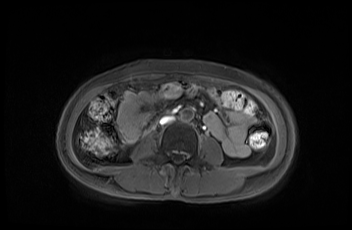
Hepatobiliary-phase MRI of the liver with Gd-EOB-DTPA, axial image.
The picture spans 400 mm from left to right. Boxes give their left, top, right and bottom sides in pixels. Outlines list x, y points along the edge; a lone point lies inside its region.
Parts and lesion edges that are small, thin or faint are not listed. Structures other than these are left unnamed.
Right back muscle group (paraspinal): outline (148, 166) (152, 167) (152, 172) (160, 171) (165, 173) (167, 178) (167, 186) (164, 191) (152, 192) (146, 190) (130, 190) (122, 186) (116, 180) (116, 178) (120, 174) (137, 173). The left back muscle group (paraspinal) occupies outline (202, 170) (205, 172) (212, 171) (219, 173) (224, 173) (225, 171) (232, 172) (243, 178) (243, 183) (237, 188) (224, 193) (186, 194) (183, 190) (183, 178) (192, 174) (200, 175).